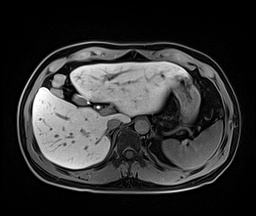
Gd-EOB-DTPA MRI, hepatobiliary phase, before liver resection, transverse slice.
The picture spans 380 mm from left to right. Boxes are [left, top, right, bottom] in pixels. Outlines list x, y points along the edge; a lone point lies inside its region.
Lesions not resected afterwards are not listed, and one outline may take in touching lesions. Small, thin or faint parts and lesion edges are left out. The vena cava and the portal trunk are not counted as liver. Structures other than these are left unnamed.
The liver is seen at outline 151,61 171,61 189,76 172,86 157,111 130,116 127,124 108,119 108,151 87,167 65,167 44,155 33,132 33,101 41,87 60,100 99,115 127,116 108,101 88,101 71,83 70,72 86,64. The spleen lies at outline 219,121 223,123 221,139 214,152 197,167 180,167 173,163 163,153 162,145 166,140 176,140 182,145 188,144 190,141 195,140.